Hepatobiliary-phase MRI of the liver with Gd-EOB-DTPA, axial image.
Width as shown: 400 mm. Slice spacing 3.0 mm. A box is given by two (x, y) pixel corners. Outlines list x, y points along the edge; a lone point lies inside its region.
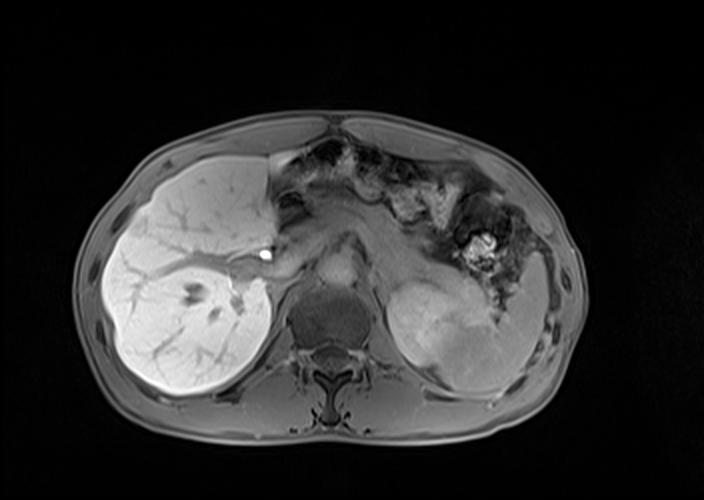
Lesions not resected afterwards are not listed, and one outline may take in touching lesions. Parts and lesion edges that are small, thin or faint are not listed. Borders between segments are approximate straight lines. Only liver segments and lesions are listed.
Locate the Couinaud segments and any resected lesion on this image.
Segment IV (left medial section): outline (218, 156) (267, 160) (269, 171) (263, 201) (271, 214) (273, 231) (265, 245) (248, 249) (174, 179) (186, 168). Segment V (right anterior section, inferior) lies at outline (172, 178) (232, 238) (249, 250) (231, 258) (231, 281) (249, 284) (252, 280) (261, 280) (263, 287) (104, 297) (102, 276) (116, 242) (128, 229) (136, 212) (152, 199) (156, 188). Segment VI (right posterior section, inferior) is seen at outline (254, 288) (265, 288) (269, 302) (267, 333) (253, 357) (217, 385) (191, 393) (170, 393) (132, 371) (116, 349) (116, 326) (104, 298).